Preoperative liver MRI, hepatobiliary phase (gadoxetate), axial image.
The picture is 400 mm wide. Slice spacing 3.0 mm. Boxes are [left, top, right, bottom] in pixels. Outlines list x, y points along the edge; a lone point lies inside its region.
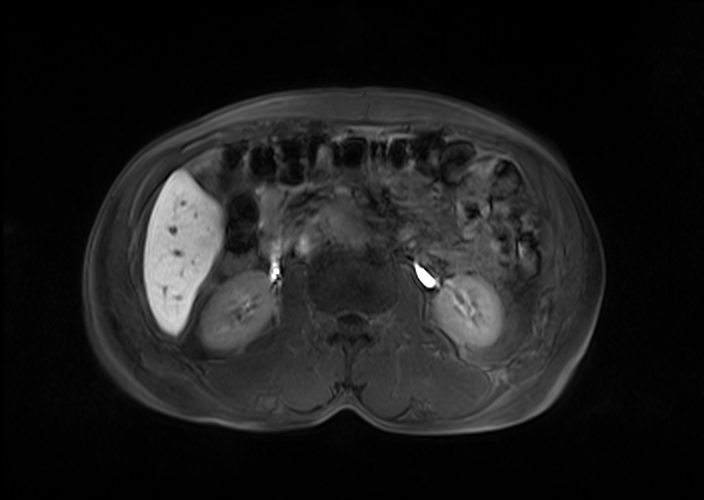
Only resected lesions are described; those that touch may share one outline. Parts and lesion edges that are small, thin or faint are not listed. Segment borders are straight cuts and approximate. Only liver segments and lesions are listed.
Segment V (right anterior section, inferior) is seen at outline 180,170 189,172 197,185 219,204 225,218 223,245 215,259 156,257 155,261 144,261 150,214 170,176. Segment VI (right posterior section, inferior): outline 156,258 213,260 199,282 189,313 177,333 168,333 158,323 148,301 144,262 155,262.
No lesion that was later resected is cut by this slice.